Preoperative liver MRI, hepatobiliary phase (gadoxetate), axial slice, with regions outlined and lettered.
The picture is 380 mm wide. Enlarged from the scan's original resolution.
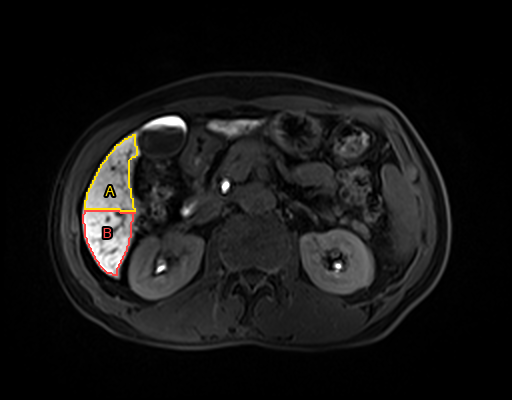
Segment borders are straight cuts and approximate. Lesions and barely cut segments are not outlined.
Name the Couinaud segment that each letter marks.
A: segment V
B: segment VI